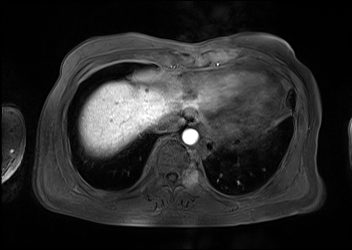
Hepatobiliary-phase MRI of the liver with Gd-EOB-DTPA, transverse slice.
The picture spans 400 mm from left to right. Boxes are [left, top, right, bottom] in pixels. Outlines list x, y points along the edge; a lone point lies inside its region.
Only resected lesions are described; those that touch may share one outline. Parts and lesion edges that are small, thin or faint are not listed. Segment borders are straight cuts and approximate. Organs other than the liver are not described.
On this slice:
- Segment IV: (152, 99)
- Segment VII: (102, 144)
- Segment VIII: (113, 110)
This slice passes through no resected lesion.